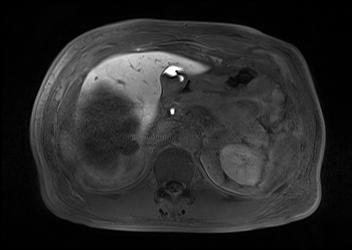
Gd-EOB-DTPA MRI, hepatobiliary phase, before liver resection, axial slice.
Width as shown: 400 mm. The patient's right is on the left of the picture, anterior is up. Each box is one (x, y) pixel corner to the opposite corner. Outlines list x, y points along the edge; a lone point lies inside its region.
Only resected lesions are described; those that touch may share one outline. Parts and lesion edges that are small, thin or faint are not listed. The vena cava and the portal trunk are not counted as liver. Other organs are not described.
{"liver": "outline 153,51 166,52 200,62 209,68 204,72 188,75 181,65 170,63 160,72 160,93 154,119 143,134 139,146 142,154 139,170 130,179 123,182 109,186 94,184 78,172 75,164 73,116 83,82 87,74 108,56 126,52", "right paraspinal musculature": "(137, 207)", "left paraspinal musculature": "outline 199,192 210,192 220,203 250,202 261,200 266,196 275,196 254,216 237,221 185,218 183,211 179,214 176,205 181,200 187,199 187,205 191,206", "hepatic lesion": "outline 99,78 113,81 135,102 137,117 140,124 136,134 136,140 139,148 138,165 137,172 133,176 122,177 115,180 99,179 89,171 78,156 73,138 74,112 84,88 91,81; 119 mm across on this slice; hypointense relative to the liver"}